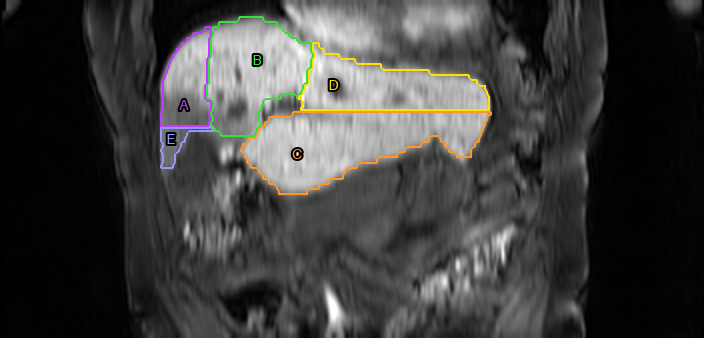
Gd-EOB-DTPA MRI, hepatobiliary phase, before liver resection, coronal reformatted image, with regions outlined and lettered.
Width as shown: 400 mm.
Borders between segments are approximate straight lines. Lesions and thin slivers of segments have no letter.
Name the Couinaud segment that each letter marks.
A: segment VIII (right anterior section, superior)
B: segment IV (left medial section)
C: segment III (left lateral section, inferior)
D: segment II (left lateral section, superior)
E: segment V (right anterior section, inferior)